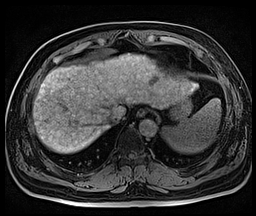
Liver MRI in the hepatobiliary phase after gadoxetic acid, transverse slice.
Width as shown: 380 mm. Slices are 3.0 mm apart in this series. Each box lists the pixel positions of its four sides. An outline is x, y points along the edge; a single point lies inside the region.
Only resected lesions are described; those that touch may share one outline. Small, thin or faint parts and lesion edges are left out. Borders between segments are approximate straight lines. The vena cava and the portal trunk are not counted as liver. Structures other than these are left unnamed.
Anatomy and findings:
- Liver: outline (126, 54) (145, 56) (161, 71) (170, 76) (181, 76) (196, 84) (196, 87) (185, 98) (162, 108) (146, 102) (119, 103) (124, 107) (124, 114) (117, 118) (111, 110) (103, 122) (108, 127) (78, 150) (59, 152) (43, 142) (35, 125) (33, 108) (47, 75) (60, 67) (87, 66)
- Spleen: outline (212, 99) (218, 100) (220, 110) (217, 128) (210, 141) (204, 147) (193, 151) (177, 149) (171, 145) (163, 136) (162, 130) (164, 128) (175, 128) (185, 124) (193, 118)
- Hepatic lesion: outline (154, 76) (157, 76) (158, 77) (158, 79) (152, 85) (150, 85) (149, 84) (149, 80); located in segment II; 18 mm across on this slice; darker than the surrounding parenchyma